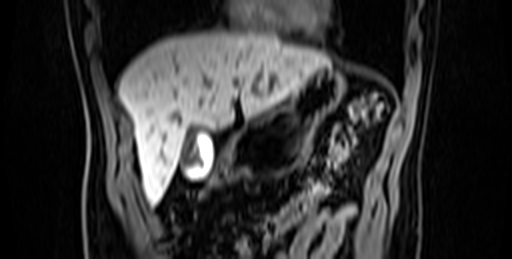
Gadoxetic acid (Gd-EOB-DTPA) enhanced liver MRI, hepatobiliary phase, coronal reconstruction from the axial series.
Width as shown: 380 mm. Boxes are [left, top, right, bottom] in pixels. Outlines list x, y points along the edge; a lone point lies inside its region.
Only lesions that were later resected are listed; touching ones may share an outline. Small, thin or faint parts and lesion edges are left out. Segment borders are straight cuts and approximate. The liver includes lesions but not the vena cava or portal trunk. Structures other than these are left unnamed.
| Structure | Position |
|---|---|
| liver | outline 193,32 270,32 283,45 301,45 303,49 325,53 329,63 326,68 313,72 294,92 255,116 244,116 242,98 237,96 233,102 231,124 225,124 223,128 189,124 177,164 161,197 150,201 144,189 134,118 120,95 122,74 157,40 191,36 |
This slice passes through no resected lesion.